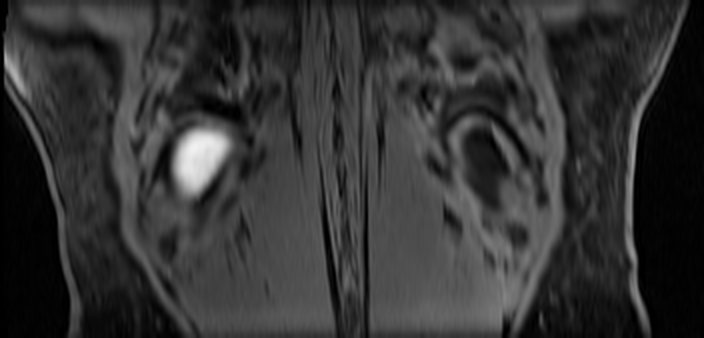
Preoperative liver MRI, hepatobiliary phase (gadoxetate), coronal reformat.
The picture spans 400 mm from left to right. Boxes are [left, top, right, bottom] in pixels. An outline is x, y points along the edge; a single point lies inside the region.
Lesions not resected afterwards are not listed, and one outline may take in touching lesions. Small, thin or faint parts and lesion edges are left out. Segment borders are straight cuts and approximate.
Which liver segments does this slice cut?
Segment 6.
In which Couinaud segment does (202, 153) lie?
Segment 6.
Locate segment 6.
[170, 121, 233, 200].